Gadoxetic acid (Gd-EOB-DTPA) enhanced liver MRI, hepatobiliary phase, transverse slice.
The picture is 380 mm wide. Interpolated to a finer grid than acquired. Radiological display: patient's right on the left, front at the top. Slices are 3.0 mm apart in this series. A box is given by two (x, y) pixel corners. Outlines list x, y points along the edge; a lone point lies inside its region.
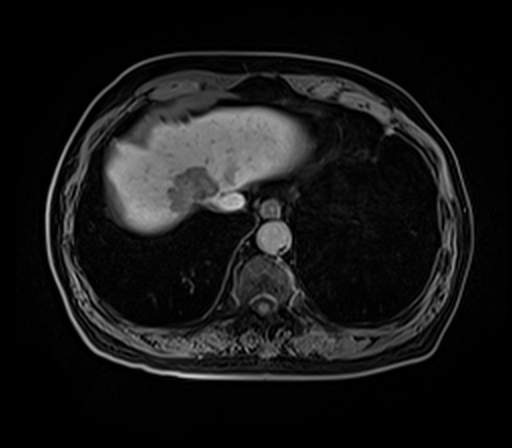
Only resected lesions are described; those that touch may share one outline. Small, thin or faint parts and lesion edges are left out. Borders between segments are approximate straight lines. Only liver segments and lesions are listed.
Couinaud segment I occupies outline (232, 190) (237, 190) (243, 196) (243, 205) (239, 209) (228, 211) (214, 205) (214, 198) (218, 194) (225, 194). Couinaud segment II occupies outline (240, 108) (263, 108) (293, 120) (307, 140) (307, 151) (289, 169) (275, 175) (252, 179) (241, 187) (232, 189) (234, 110). Couinaud segment IV: outline (220, 110) (233, 110) (231, 191) (214, 195) (154, 128) (160, 124) (187, 124). Couinaud segment VII occupies outline (158, 208) (187, 208) (187, 211) (171, 225) (157, 231) (134, 229) (120, 215) (120, 210) (157, 210). Couinaud segment VIII lies at outline (152, 130) (159, 134) (185, 165) (211, 190) (211, 197) (196, 201) (189, 207) (157, 209) (118, 209) (112, 203) (114, 188) (108, 179) (106, 164) (114, 148) (120, 142) (141, 144) (146, 141). The hepatic lesion lies at outline (190, 166) (201, 166) (215, 178) (219, 182) (219, 191) (207, 199) (196, 201) (181, 213) (174, 213) (168, 201) (168, 186) (178, 172), in Couinaud segment VIII with extension into Couinaud segment IV, 42 mm across on this slice, darker than the surrounding parenchyma.